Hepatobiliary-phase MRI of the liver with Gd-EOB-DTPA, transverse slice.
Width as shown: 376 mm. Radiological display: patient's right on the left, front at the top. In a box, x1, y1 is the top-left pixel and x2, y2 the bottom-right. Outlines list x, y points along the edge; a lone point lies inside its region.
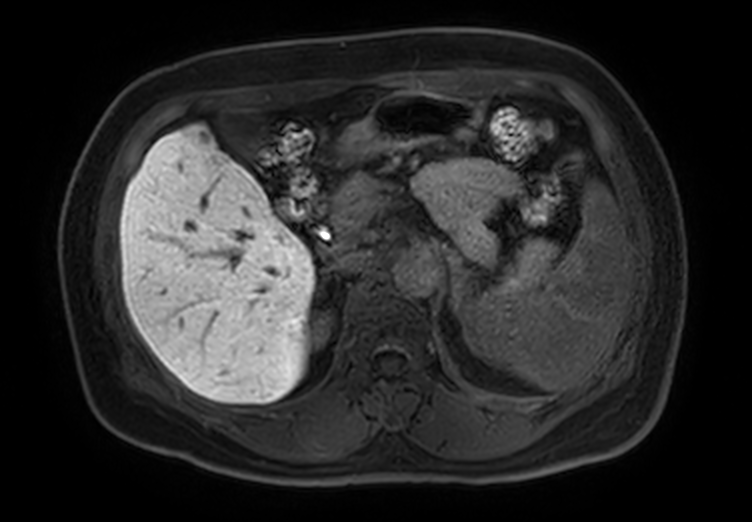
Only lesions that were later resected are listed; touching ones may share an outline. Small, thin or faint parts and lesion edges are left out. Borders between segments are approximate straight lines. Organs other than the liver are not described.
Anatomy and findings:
- Couinaud segment V: x1=120 y1=122 x2=313 y2=279
- Couinaud segment VI: x1=122 y1=274 x2=313 y2=403
- Lesion: x1=182 y1=124 x2=215 y2=149; located in Couinaud segment V; longest diameter 19 mm here; hypointense to the surrounding liver